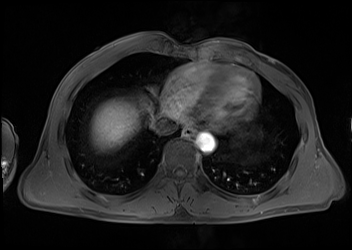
Liver MRI in the hepatobiliary phase after gadoxetic acid: 6 axial images, cranial to caudal.
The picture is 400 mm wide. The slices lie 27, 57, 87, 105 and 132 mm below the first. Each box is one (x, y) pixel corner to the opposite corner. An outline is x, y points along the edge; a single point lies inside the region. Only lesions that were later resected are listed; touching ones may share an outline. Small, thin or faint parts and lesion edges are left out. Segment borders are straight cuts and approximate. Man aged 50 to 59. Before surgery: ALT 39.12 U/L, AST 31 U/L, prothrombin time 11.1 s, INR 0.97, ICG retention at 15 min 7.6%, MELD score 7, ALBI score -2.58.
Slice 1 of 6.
Shows segment VIII.
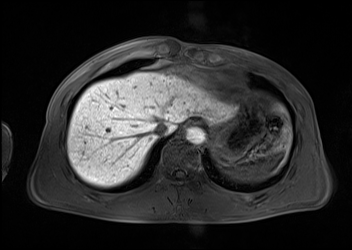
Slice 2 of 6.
Shows segments I, II, IV, VII and VIII.
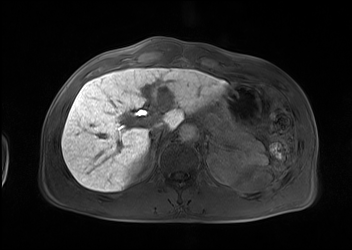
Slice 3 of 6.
Shows segments I, III, IV, VII and VIII. Lesion at (156, 85) to (175, 111), in segment III, longest diameter 32 mm here, hypointense relative to the liver.
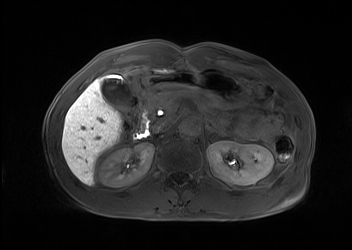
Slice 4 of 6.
Shows segments III, V and VI.
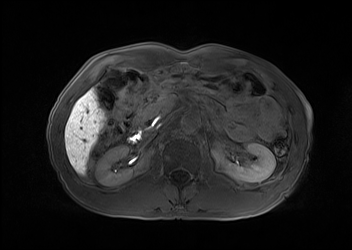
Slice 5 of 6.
Shows segments V and VI.
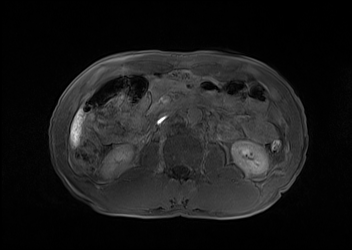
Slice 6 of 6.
Shows the liver.
Impression: lesion in segments II and III, up to 32 mm across; later resected. Pathology after resection: hepatocellular carcinoma. Non-tumoral liver on pathology: fibrosis or cirrhosis.
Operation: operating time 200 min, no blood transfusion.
No post-hepatectomy liver failure of grade B or C was recorded.